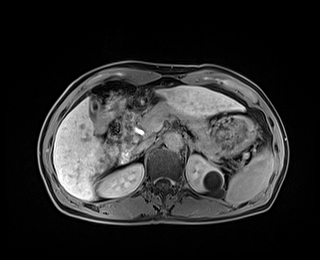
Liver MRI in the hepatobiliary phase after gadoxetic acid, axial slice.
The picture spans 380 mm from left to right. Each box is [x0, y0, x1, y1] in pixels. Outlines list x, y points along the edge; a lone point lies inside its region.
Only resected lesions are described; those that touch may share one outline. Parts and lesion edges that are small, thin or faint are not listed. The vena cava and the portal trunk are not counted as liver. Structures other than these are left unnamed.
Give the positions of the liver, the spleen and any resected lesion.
The liver is seen at outline 87,97 89,98 88,115 94,126 97,139 103,145 113,146 117,150 116,152 109,152 96,162 95,173 91,177 91,182 95,191 95,195 97,197 95,200 83,200 68,192 61,184 53,162 53,145 56,132 60,124 64,118 and outline 176,85 201,86 208,88 230,96 242,104 246,110 224,110 209,116 196,118 190,117 184,113 174,110 165,100 153,93 154,90 170,88. Spleen: outline 262,153 266,153 269,156 271,168 271,172 263,187 255,194 239,202 234,202 228,199 227,196 232,181 239,174 245,171 255,161 258,155.
This slice passes through no resected lesion.